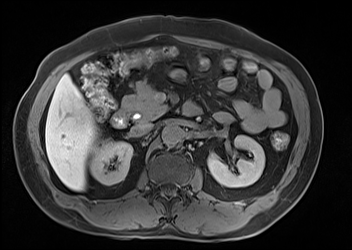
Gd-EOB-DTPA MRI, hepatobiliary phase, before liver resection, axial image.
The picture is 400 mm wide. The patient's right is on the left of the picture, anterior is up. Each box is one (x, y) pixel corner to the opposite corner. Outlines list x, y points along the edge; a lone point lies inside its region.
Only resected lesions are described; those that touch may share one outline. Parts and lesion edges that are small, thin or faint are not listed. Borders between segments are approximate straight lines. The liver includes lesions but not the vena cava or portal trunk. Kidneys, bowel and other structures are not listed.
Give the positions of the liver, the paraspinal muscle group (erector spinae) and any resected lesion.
The liver occupies (46, 73) to (93, 190). The right paraspinal muscle group (erector spinae) is seen at (92, 198) to (164, 227). Left paraspinal muscle group (erector spinae): (173, 202) to (244, 232).